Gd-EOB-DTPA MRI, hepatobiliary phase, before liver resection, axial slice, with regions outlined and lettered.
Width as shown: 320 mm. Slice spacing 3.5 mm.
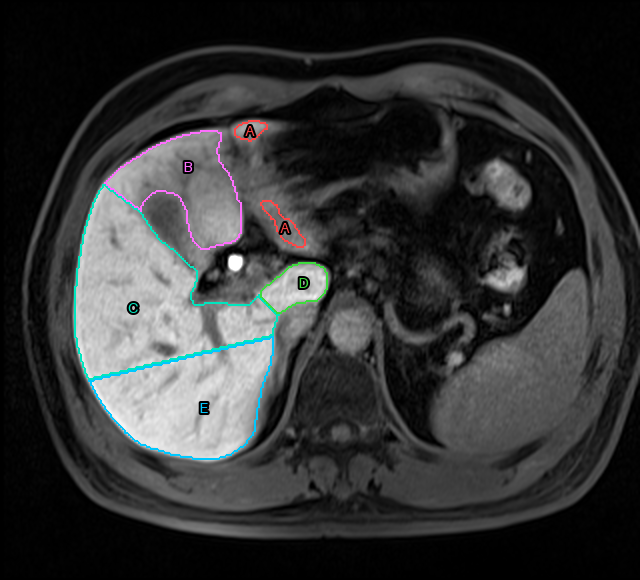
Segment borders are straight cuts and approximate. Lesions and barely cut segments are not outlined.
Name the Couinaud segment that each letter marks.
A: segment III
B: segment IV
C: segment V
D: segment I
E: segment VI